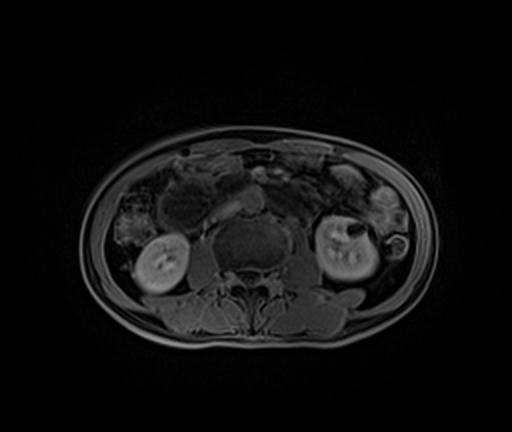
Liver MRI in the hepatobiliary phase after gadoxetic acid, axial slice.
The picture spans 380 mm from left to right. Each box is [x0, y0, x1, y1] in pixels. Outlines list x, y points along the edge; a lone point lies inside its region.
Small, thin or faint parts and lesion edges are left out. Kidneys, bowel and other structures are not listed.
The right paraspinal musculature occupies outline 214,280 227,280 229,295 239,296 245,300 247,327 233,331 176,331 162,319 162,306 176,300 193,298. The left paraspinal musculature occupies outline 294,290 317,290 324,300 343,306 345,323 341,331 327,337 308,335 307,329 302,329 301,333 295,335 258,335 254,329 254,312 263,310 274,300 279,300 284,294 291,294.